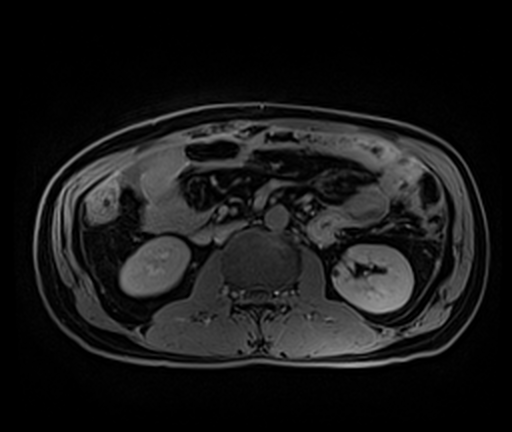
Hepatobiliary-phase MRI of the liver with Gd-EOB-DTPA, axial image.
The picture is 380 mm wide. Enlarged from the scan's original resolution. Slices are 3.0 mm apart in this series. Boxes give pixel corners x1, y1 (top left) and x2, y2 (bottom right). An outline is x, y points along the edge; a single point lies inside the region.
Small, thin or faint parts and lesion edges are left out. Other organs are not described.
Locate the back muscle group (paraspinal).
The right back muscle group (paraspinal) lies at outline 234,314 243,314 253,320 259,330 257,339 247,344 251,353 242,353 241,349 237,350 237,355 188,353 164,349 146,341 146,332 160,322 211,322 220,316 233,320. Left back muscle group (paraspinal): outline 296,314 306,322 361,322 375,335 373,341 361,349 315,355 286,355 280,351 276,357 270,353 272,342 264,339 262,324 280,316 285,316 281,322 285,324.